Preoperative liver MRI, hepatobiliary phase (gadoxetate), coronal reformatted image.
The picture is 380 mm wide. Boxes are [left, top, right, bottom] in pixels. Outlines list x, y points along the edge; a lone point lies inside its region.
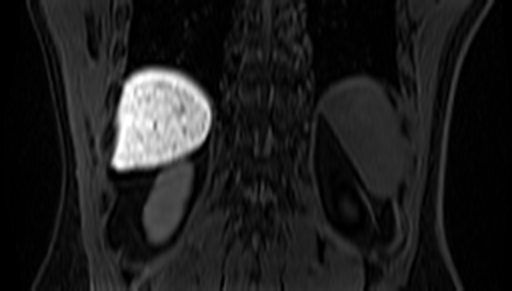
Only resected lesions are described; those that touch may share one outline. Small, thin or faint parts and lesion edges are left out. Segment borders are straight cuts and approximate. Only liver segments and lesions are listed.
On this slice:
- Segment VI (right posterior section, inferior): outline 120,105 205,105 205,136 194,149 190,149 182,157 164,161 162,165 150,165 148,169 117,169 114,154 120,132
- Segment VII (right posterior section, superior): outline 150,69 155,73 173,73 175,77 188,81 199,90 205,104 120,104 122,94 132,77 136,77 138,73 148,73